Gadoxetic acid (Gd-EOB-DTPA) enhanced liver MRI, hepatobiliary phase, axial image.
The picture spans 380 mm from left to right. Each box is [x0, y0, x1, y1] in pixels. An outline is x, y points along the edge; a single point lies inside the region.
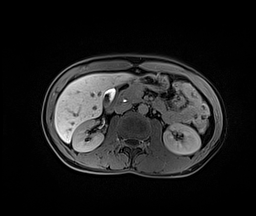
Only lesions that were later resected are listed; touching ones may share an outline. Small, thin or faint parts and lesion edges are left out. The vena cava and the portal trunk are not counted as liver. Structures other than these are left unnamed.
Liver: outline 115,73 125,73 130,75 130,76 118,84 107,87 103,92 101,111 99,115 81,122 72,132 69,142 66,142 63,140 56,129 55,111 58,99 66,87 70,83 84,76 93,74. The right back muscle group (paraspinal) is seen at outline 109,147 112,148 112,152 115,155 122,155 127,157 128,162 125,168 121,170 112,170 110,166 95,166 81,159 81,154 96,155 99,153 102,153. The left back muscle group (paraspinal) is seen at outline 157,153 165,155 181,156 188,158 189,161 184,167 171,172 140,171 136,166 136,160 138,157 151,155 155,156.
This slice passes through no resected lesion.